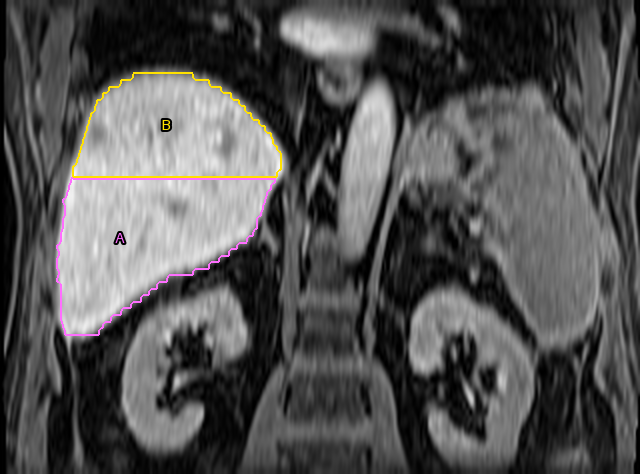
Liver MRI in the hepatobiliary phase after gadoxetic acid, coronal reformat, with lettered outlines.
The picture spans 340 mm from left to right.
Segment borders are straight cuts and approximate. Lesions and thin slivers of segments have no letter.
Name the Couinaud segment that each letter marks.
A: segment VI
B: segment VII